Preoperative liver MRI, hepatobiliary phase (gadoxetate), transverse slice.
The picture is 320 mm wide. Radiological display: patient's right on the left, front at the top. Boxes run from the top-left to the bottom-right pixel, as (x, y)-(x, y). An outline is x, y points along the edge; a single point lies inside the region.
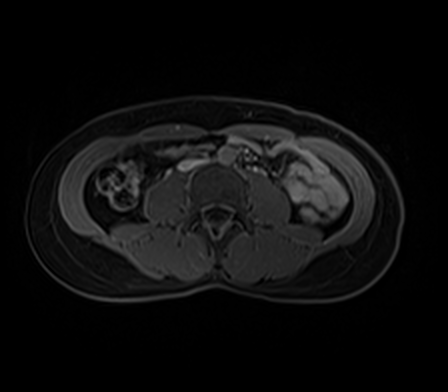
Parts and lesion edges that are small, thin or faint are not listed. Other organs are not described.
The right paraspinal musculature is seen at (126, 230)-(209, 279). The left paraspinal musculature lies at (224, 226)-(309, 281).